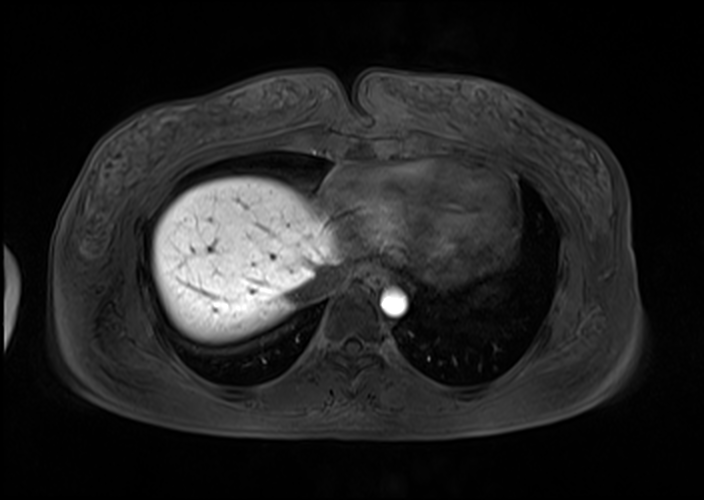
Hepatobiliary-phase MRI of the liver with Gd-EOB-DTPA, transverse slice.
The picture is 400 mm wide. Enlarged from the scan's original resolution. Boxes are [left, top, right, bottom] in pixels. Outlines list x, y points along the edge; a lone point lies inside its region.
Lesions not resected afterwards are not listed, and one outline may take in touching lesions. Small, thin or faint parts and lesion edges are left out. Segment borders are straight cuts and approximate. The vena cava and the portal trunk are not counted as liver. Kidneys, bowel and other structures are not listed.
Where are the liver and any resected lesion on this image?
The liver lies at outline 240,176 271,178 299,190 321,212 323,221 335,236 337,247 333,255 313,266 313,279 283,294 283,299 295,306 291,313 247,337 208,343 184,333 172,321 164,305 154,277 154,228 164,212 188,190 200,184.